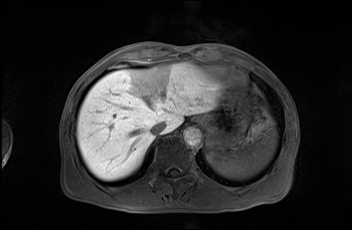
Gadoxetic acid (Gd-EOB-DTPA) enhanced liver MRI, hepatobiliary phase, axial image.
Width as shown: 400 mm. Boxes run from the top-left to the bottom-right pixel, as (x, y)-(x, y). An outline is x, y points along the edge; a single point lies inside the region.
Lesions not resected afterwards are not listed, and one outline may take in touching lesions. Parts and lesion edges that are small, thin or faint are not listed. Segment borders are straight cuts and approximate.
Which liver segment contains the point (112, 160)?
Segment 7.
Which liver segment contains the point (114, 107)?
Segment 8.
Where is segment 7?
Outline (145, 132) (149, 132) (153, 138) (144, 150) (138, 168) (126, 177) (117, 180) (105, 180) (99, 178) (87, 167) (80, 154) (80, 146) (114, 140) (120, 137).
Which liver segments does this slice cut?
Segments 1, 2, 4, 7 and 8.
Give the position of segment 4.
Outline (163, 65) (166, 65) (168, 112) (158, 118) (128, 72) (122, 69) (147, 69).